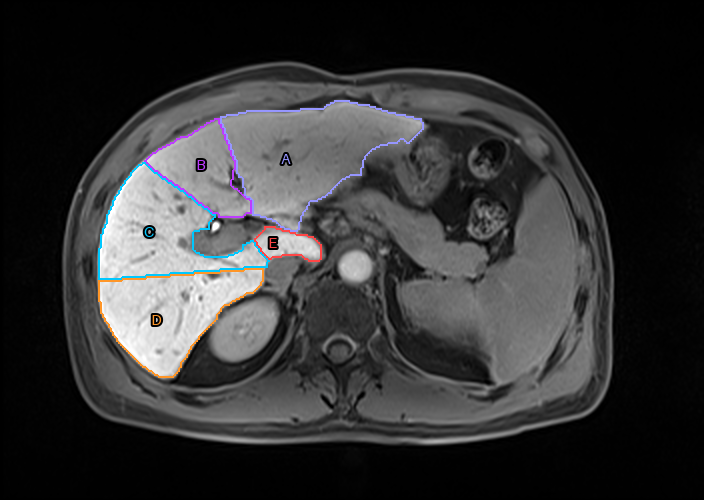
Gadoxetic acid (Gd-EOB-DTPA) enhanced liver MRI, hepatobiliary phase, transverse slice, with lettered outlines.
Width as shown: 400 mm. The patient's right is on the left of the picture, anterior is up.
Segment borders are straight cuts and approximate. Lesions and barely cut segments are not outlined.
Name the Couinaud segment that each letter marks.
A: S3
B: S4
C: S5
D: S6
E: S1